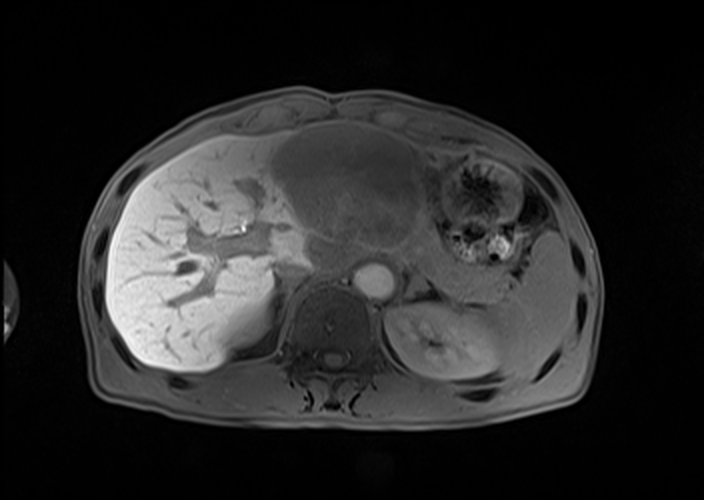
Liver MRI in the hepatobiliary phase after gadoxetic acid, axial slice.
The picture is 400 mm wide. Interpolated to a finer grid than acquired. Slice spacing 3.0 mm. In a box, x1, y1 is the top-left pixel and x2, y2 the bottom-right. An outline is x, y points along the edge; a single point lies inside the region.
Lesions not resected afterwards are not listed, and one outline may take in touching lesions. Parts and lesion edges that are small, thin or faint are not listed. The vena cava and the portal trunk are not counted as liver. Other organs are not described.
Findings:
- Liver: x1=104 y1=120 x2=427 y2=373
- Spleen: x1=496 y1=232 x2=565 y2=371
- Hepatic lesion: x1=272 y1=124 x2=425 y2=271; measuring 94 mm on this slice; hypointense relative to the liver